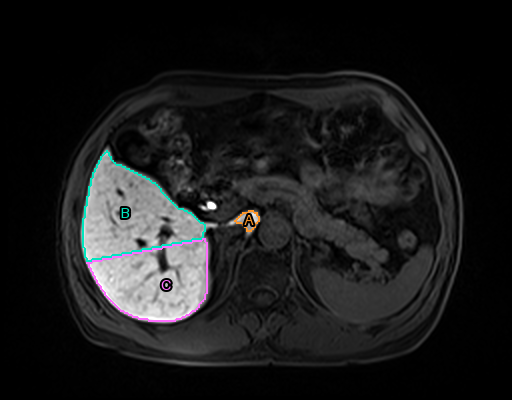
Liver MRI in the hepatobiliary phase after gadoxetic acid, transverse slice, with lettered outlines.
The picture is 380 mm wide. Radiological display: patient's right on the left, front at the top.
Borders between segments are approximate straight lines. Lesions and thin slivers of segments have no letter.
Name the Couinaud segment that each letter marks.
A: segment I (caudate lobe)
B: segment V (right anterior section, inferior)
C: segment VI (right posterior section, inferior)